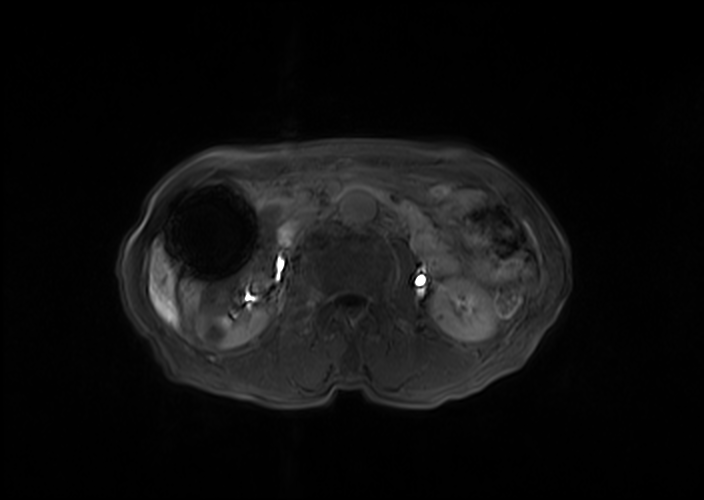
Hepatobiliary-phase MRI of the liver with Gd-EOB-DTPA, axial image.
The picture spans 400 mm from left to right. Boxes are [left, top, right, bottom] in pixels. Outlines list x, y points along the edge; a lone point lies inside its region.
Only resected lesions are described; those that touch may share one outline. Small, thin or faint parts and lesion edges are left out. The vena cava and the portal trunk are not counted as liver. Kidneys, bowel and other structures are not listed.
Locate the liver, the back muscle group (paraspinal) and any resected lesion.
Liver: [148, 236, 177, 327]. The right back muscle group (paraspinal) lies at (292, 362). The left back muscle group (paraspinal) lies at [362, 332, 479, 391].